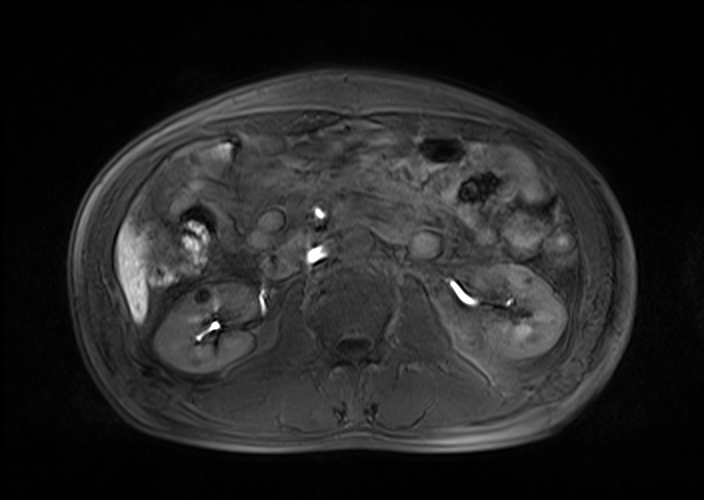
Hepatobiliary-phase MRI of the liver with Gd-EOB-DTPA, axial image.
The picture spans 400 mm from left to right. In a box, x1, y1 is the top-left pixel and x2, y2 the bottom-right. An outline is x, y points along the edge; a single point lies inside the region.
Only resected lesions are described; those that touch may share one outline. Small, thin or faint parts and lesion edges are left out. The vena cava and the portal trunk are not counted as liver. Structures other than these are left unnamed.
The liver occupies outline 124,228 129,230 129,233 131,234 131,237 139,250 139,261 141,262 141,269 143,270 143,281 145,282 145,313 141,319 136,319 134,317 134,314 130,309 130,302 128,301 126,290 124,289 122,280 120,279 118,240 120,239 120,232. The right paraspinal musculature lies at (298, 405). The left paraspinal musculature lies at (422, 400).
No lesion that was later resected is cut by this slice.